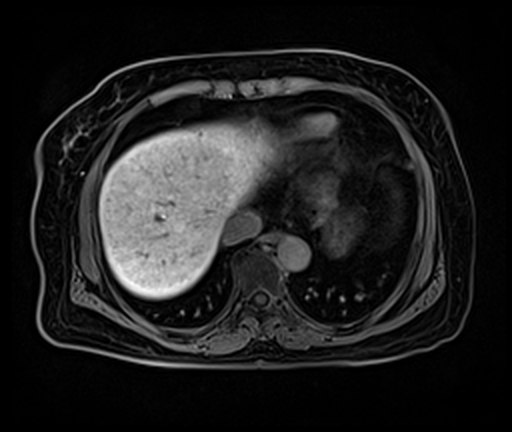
Gd-EOB-DTPA MRI, hepatobiliary phase, before liver resection, transverse slice.
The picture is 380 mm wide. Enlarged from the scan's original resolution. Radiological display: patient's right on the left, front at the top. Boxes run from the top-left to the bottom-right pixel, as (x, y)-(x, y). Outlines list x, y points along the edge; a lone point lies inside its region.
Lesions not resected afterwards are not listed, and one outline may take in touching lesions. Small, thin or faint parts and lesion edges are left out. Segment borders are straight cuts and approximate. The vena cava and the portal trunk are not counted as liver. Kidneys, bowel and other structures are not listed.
{"liver": "(100, 124)-(273, 297)"}
No resected lesion lies on this slice.